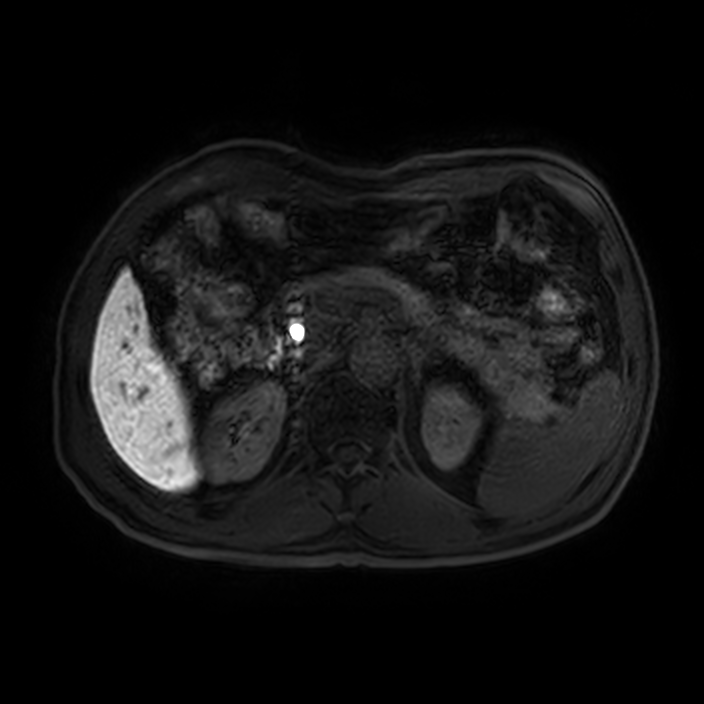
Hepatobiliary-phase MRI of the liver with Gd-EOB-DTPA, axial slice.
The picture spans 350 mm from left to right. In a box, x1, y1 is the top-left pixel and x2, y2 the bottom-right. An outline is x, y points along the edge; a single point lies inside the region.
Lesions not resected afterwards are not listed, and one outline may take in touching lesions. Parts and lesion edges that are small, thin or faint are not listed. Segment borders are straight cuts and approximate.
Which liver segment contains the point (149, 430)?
Segment 6.
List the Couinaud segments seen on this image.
Segments 5 and 6.